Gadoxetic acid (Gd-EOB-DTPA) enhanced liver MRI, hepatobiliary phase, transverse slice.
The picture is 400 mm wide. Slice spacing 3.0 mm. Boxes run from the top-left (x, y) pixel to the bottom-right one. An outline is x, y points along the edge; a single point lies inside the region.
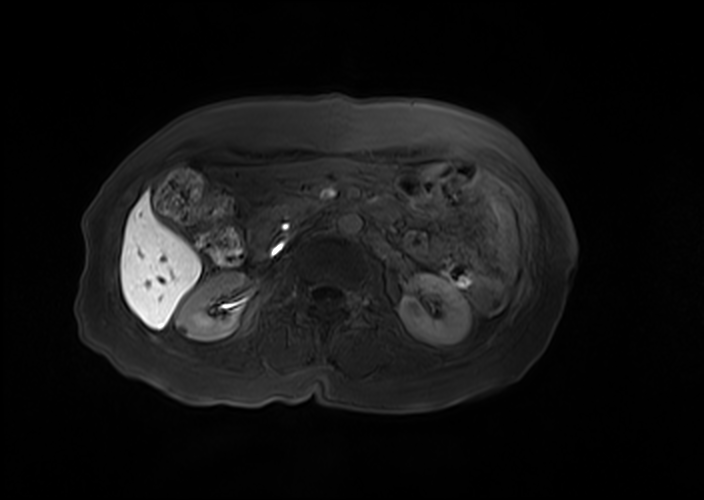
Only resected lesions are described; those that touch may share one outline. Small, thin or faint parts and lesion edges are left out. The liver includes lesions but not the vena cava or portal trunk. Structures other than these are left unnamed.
Anatomy and findings:
- Liver: outline 148,188 151,215 173,230 201,262 199,277 177,302 161,329 146,325 122,291 126,224
- Right paraspinal muscle group (erector spinae): (269, 347)
- Left paraspinal muscle group (erector spinae): (356, 353)